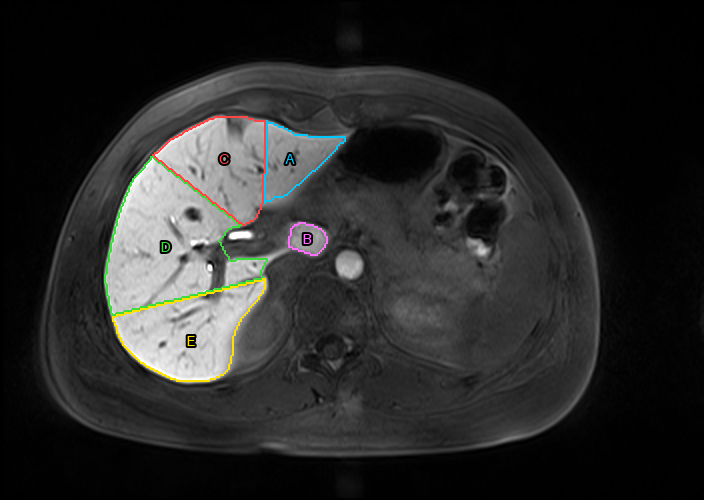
Gd-EOB-DTPA MRI, hepatobiliary phase, before liver resection, transverse slice, with regions outlined and lettered.
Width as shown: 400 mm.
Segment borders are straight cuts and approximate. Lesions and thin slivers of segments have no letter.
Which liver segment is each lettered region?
A: segment III (left lateral section, inferior)
B: segment I (caudate lobe)
C: segment IV (left medial section)
D: segment V (right anterior section, inferior)
E: segment VI (right posterior section, inferior)